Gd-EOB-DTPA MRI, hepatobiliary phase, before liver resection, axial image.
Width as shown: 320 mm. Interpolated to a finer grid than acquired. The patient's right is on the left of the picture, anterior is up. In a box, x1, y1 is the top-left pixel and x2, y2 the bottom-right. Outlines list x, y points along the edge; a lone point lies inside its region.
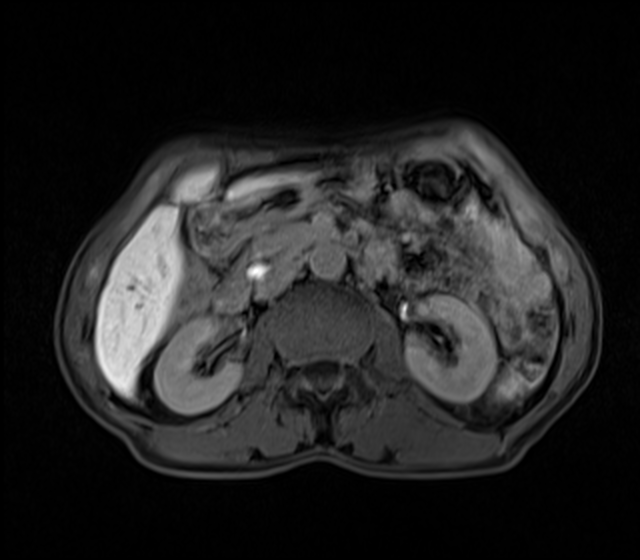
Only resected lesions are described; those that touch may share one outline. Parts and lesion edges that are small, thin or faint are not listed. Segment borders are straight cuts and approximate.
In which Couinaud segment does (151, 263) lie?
Couinaud segment V.
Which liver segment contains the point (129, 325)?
Couinaud segment VI.
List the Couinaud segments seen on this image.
Couinaud segments III, IV, V and VI.